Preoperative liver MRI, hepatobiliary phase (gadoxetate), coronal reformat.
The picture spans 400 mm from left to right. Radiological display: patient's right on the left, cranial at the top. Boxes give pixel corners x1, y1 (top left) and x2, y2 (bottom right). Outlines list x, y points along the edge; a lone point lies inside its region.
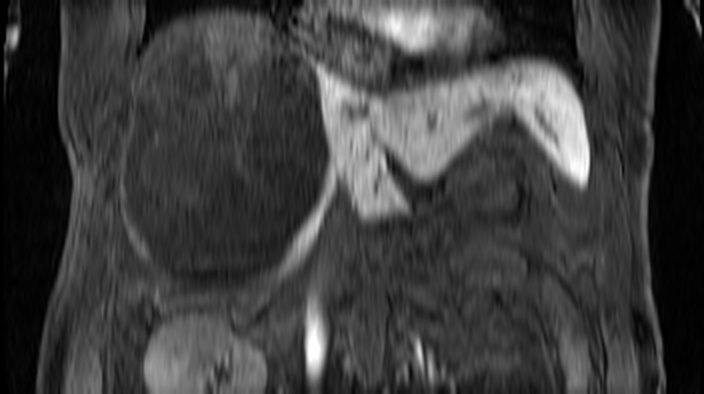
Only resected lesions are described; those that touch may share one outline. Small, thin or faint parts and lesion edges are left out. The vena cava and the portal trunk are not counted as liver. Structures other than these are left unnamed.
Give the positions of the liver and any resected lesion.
Liver: outline 201,6 262,12 305,44 305,62 365,99 510,68 525,55 554,62 585,112 587,189 562,177 522,116 497,110 434,184 419,184 383,149 410,214 359,221 348,186 335,184 307,257 260,301 155,301 122,220 124,124 144,50 161,25. The lesion lies at outline 181,31 278,31 275,47 298,49 321,81 323,127 331,149 327,189 311,226 295,241 291,257 279,266 260,301 163,301 146,269 148,260 134,250 126,232 122,155 146,56, measuring 167 mm on this slice, darker than the surrounding parenchyma.